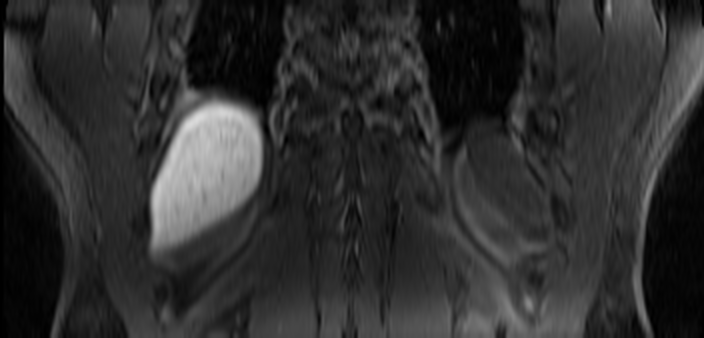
Hepatobiliary-phase MRI of the liver with Gd-EOB-DTPA, coronal reformat.
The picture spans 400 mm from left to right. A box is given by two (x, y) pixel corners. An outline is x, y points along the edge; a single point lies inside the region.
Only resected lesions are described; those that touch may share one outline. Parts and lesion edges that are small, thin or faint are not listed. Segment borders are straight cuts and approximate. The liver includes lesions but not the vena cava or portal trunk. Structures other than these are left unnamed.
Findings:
- Liver: (150, 106)-(263, 247)
- Spleen: outline (483, 148) (492, 148) (497, 157) (502, 158) (503, 162) (508, 164) (515, 174) (519, 175) (521, 188) (517, 191) (517, 194) (512, 194) (512, 191) (505, 189) (502, 184) (495, 184) (493, 179) (486, 178) (486, 159) (482, 157)
This slice passes through no resected lesion.